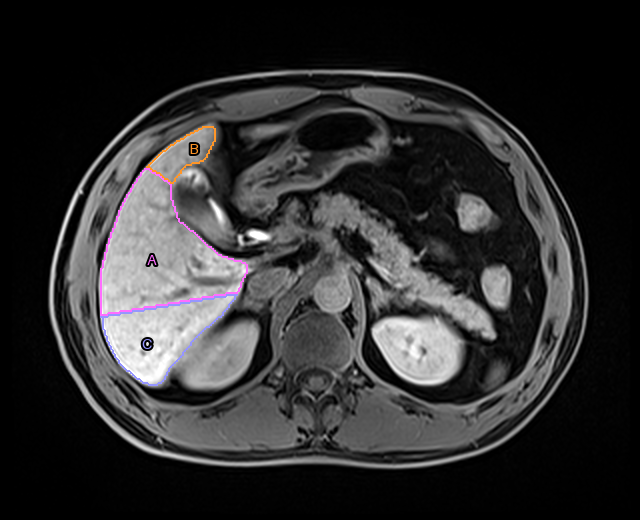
Liver MRI in the hepatobiliary phase after gadoxetic acid, transverse slice, with lettered outlines.
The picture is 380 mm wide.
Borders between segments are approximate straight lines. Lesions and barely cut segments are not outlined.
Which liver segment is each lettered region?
A: segment V
B: segment IV
C: segment VI